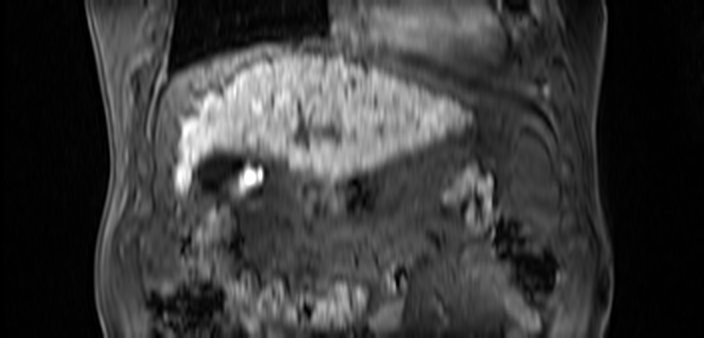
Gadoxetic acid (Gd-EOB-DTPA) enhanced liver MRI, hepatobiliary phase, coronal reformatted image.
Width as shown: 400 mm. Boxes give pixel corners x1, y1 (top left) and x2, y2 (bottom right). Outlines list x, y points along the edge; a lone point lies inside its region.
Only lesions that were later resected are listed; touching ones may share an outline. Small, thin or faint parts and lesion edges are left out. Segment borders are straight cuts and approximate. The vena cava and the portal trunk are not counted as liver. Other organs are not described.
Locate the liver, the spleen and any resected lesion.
The liver lies at outline 283,53 344,53 353,69 390,69 439,95 458,95 475,120 460,136 397,152 392,163 342,179 291,173 288,163 238,152 201,152 187,194 176,194 186,122 241,69. The spleen lies at outline 521,137 535,138 541,157 547,159 547,167 553,170 559,196 556,205 525,205 528,196 514,194 512,159 516,157 516,149 522,146.
No resected lesion lies on this slice.